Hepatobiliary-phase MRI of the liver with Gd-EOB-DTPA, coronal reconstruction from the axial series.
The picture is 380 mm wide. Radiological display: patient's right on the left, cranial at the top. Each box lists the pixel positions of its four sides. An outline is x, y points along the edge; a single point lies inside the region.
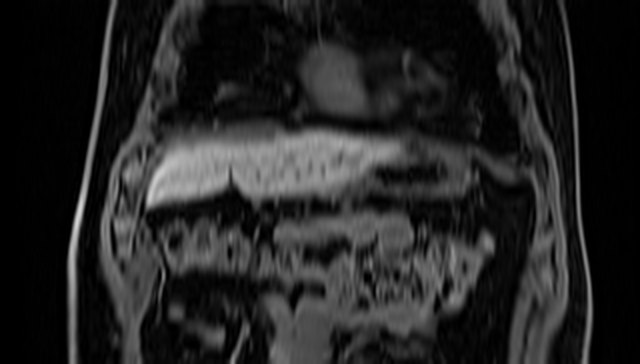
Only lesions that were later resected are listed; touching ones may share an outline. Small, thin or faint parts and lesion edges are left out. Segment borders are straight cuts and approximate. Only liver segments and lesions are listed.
{"segment II": "outline (297, 131) (346, 131) (349, 137) (383, 137) (385, 142) (399, 142) (399, 155) (392, 161) (377, 161) (350, 181) (234, 180) (251, 162) (258, 162) (268, 155) (276, 137) (294, 137)", "segment III": "outline (236, 182) (343, 182) (343, 185) (335, 186) (332, 191) (291, 191) (288, 196) (247, 196)", "segment IV": "outline (254, 137) (275, 137) (275, 140) (266, 156) (251, 161) (236, 176) (231, 176) (222, 191) (195, 196) (192, 201) (148, 200) (154, 173) (174, 147) (188, 147) (190, 142) (252, 142)"}